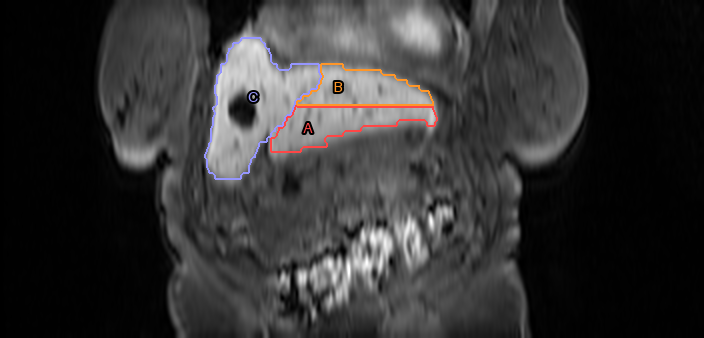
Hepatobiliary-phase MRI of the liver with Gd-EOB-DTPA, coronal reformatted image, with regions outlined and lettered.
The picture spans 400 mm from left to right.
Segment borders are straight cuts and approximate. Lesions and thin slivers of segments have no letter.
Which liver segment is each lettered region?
A: S3
B: S2
C: S4